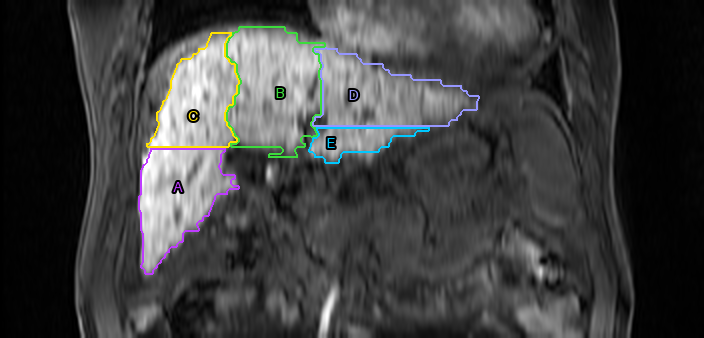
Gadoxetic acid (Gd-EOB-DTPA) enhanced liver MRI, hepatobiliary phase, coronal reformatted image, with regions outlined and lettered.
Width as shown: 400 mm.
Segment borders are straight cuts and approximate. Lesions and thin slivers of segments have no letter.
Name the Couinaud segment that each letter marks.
A: segment V (right anterior section, inferior)
B: segment IV (left medial section)
C: segment VIII (right anterior section, superior)
D: segment II (left lateral section, superior)
E: segment III (left lateral section, inferior)